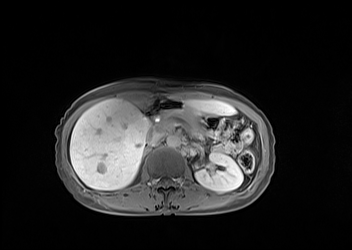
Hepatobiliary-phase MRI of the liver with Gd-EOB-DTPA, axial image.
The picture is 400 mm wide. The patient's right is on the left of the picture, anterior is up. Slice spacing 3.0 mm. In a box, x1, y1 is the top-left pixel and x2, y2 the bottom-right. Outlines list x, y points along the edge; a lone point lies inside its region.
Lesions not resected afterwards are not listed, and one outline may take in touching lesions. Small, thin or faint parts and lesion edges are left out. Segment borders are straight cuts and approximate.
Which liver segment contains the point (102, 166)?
S6.
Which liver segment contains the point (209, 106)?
S3.
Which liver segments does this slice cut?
S3, S5 and S6.
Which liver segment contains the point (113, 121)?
S5.